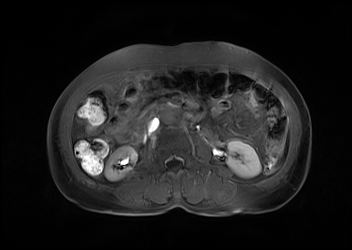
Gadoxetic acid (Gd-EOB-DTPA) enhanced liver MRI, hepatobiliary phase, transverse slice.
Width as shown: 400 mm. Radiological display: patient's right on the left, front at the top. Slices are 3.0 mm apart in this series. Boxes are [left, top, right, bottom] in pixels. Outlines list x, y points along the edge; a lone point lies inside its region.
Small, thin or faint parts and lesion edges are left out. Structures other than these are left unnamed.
The right paraspinal muscle group lies at (136, 191). The left paraspinal muscle group is seen at (210, 188).